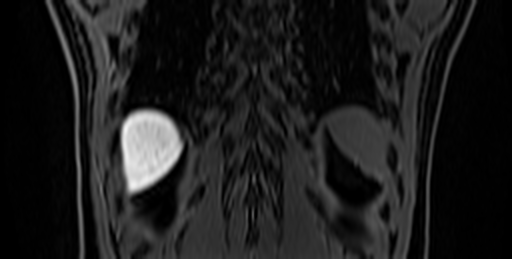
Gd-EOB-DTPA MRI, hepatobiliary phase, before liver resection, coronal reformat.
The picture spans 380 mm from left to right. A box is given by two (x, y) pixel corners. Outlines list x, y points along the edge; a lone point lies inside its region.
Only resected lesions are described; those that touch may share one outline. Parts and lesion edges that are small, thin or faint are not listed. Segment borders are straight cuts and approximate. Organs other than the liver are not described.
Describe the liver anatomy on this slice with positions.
Couinaud segment VI: outline (121, 145) (179, 146) (179, 148) (177, 150) (177, 160) (168, 173) (159, 177) (147, 189) (139, 189) (137, 193) (128, 193) (128, 183) (122, 176) (124, 167) (120, 164) (124, 152) (120, 148). Couinaud segment VII occupies outline (139, 109) (154, 109) (156, 113) (164, 113) (177, 134) (175, 140) (179, 145) (123, 145) (124, 122) (131, 113) (137, 113).